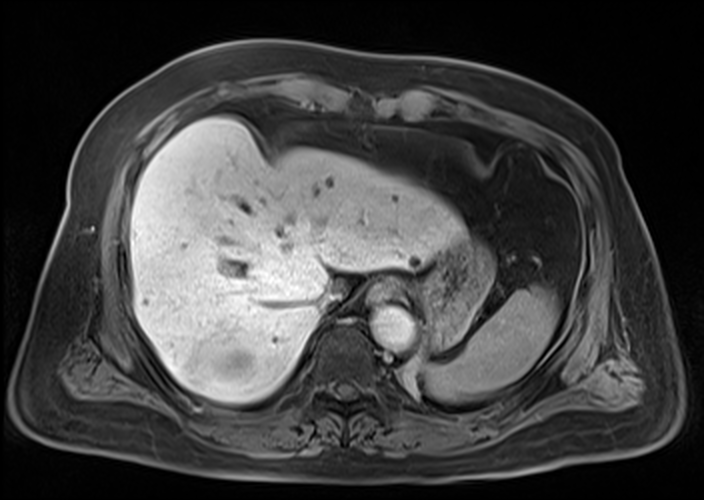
Gadoxetic acid (Gd-EOB-DTPA) enhanced liver MRI, hepatobiliary phase, axial slice.
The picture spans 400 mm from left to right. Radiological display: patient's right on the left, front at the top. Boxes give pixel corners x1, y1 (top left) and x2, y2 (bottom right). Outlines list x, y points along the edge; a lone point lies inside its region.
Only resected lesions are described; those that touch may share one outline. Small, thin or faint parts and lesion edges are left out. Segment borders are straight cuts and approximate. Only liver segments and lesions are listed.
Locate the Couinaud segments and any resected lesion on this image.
Segment II (left lateral section, superior) lies at outline 292,148 313,148 353,158 368,168 445,200 463,218 461,241 443,255 413,269 376,267 369,271 354,271 324,263 316,253 292,171. Segment IV (left medial section) occupies outline 208,116 237,120 255,140 263,163 270,170 278,167 286,152 291,152 291,171 317,259 327,272 327,285 304,281 293,271 138,189 142,170 160,148 186,126. Segment VII (right posterior section, superior) occupies outline 278,306 311,306 317,312 317,323 307,336 291,373 269,393 251,403 216,401 182,387 138,323 146,318. Segment VIII (right anterior section, superior) is seen at outline 138,190 293,272 304,282 323,286 317,305 278,305 138,319 134,311 130,267 130,214.